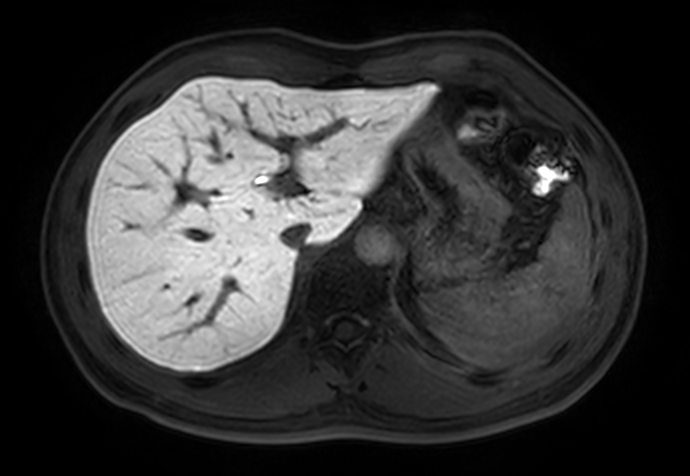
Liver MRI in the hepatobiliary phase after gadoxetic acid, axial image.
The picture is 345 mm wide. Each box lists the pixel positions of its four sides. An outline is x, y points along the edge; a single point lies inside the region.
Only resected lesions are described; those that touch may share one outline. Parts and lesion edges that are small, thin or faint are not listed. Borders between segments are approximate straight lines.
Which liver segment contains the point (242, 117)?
Segment IV.
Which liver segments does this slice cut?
Segments I, III, IV, VII and VIII.